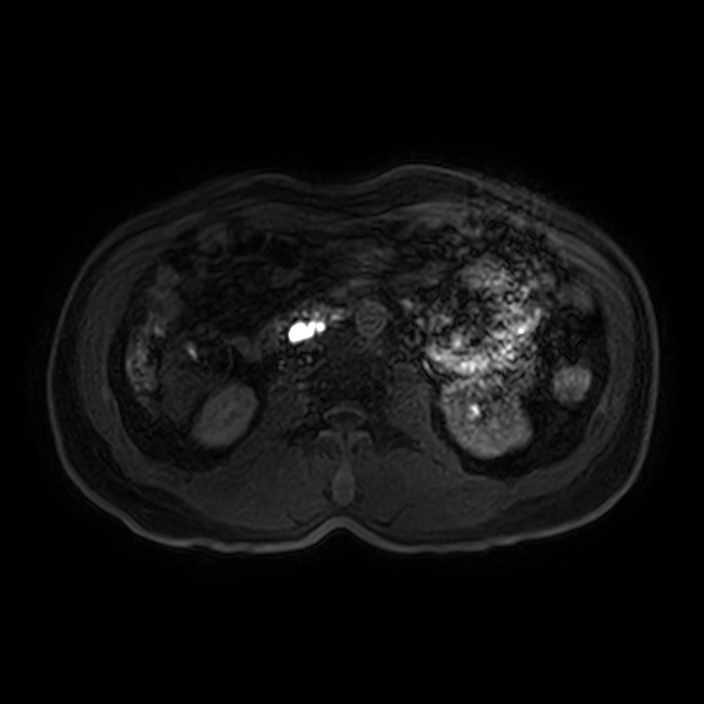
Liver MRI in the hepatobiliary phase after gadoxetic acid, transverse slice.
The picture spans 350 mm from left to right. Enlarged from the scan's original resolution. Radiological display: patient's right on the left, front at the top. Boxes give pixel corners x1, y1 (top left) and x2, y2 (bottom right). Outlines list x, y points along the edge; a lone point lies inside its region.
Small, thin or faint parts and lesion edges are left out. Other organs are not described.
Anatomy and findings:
- Right paraspinal musculature: x1=196 y1=446 x2=341 y2=527
- Left paraspinal musculature: x1=358 y1=446 x2=505 y2=535